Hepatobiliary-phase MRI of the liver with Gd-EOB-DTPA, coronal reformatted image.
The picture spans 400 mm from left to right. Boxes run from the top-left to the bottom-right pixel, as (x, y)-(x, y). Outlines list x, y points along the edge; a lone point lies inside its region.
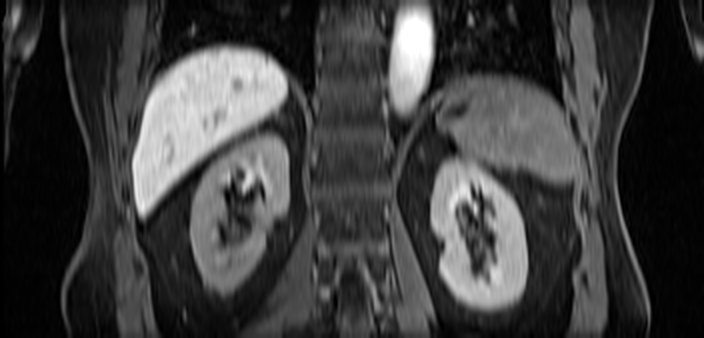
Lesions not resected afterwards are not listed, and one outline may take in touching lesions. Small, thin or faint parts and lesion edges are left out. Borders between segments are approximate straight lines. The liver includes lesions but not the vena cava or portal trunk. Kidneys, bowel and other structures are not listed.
The liver lies at outline (208, 48) (245, 48) (247, 53) (260, 53) (263, 58) (270, 58) (285, 75) (281, 104) (263, 120) (257, 120) (254, 126) (227, 136) (214, 152) (201, 157) (198, 163) (191, 165) (188, 173) (176, 179) (167, 194) (159, 196) (154, 210) (139, 216) (134, 199) (132, 159) (150, 91) (156, 88) (160, 75) (172, 69) (181, 58) (206, 53). Spleen: outline (465, 79) (512, 79) (515, 85) (527, 85) (548, 100) (559, 125) (565, 128) (567, 167) (573, 172) (564, 179) (543, 179) (520, 163) (468, 157) (464, 143) (442, 120) (442, 107) (448, 104) (450, 91).
No resected lesion lies on this slice.